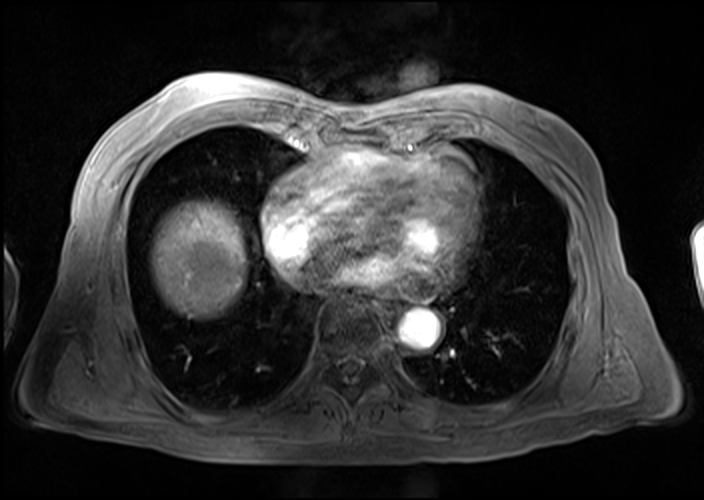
Gadoxetic acid (Gd-EOB-DTPA) enhanced liver MRI, hepatobiliary phase, transverse slice.
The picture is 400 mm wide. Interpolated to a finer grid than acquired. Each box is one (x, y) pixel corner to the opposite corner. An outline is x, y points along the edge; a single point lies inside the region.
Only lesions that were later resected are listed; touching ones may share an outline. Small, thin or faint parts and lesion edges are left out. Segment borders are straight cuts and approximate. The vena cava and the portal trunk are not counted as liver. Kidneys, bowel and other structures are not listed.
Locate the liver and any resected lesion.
Liver: (150, 200) to (245, 317).